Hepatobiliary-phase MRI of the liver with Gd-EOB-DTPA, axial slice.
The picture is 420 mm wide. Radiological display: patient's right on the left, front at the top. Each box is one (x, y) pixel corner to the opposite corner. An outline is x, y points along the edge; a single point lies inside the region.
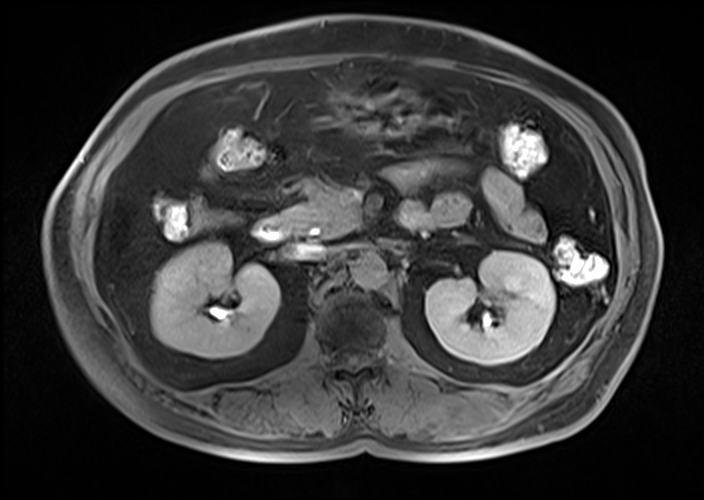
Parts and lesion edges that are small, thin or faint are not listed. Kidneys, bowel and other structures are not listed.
Right paraspinal muscle group: outline 302,380 315,380 322,386 330,382 345,382 351,386 351,399 341,406 341,425 333,435 316,431 291,437 262,437 232,429 216,417 216,408 226,396 271,396. The left paraspinal muscle group lies at outline 398,374 429,380 444,394 491,394 505,404 507,415 493,427 457,439 384,433 372,421 374,412 364,399 364,386 370,382 385,384.